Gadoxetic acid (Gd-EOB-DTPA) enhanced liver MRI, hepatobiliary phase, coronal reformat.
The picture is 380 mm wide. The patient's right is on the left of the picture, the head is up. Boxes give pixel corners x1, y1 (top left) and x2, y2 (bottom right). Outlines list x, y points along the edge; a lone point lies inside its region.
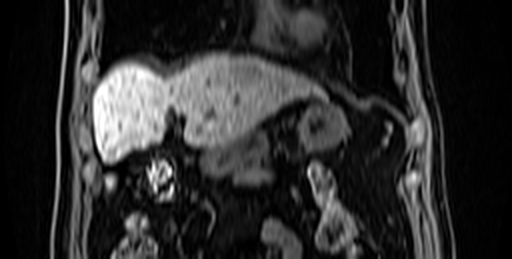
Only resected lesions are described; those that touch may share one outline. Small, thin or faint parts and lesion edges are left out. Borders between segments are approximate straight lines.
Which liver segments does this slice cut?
Segments II, III and IV.
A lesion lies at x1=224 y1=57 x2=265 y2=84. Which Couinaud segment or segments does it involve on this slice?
Segment II.
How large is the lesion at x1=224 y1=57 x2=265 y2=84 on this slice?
About 33 mm.
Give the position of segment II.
Outline 218,53 227,53 229,57 261,57 271,65 291,69 293,73 300,73 309,81 314,81 323,90 325,99 320,96 297,96 276,109 194,108 214,71 212,57 216,57.
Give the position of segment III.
Outline 191,109 274,109 275,112 259,120 244,137 228,141 226,145 189,145 184,130 186,114.
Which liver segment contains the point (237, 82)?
Segment II.
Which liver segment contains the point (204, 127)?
Segment III.